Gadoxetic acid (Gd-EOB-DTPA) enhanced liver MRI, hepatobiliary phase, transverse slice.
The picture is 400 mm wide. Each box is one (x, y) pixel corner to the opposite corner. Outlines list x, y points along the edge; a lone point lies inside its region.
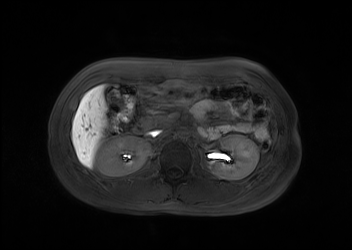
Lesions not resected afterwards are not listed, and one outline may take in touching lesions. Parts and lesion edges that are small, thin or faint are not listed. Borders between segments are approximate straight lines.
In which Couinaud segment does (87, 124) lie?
S5.
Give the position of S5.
Outline 101,84 106,84 106,85 104,88 105,110 100,137 96,144 75,152 75,148 72,143 72,124 75,113 78,109 82,97 88,91.
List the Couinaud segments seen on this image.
S5 and S6.